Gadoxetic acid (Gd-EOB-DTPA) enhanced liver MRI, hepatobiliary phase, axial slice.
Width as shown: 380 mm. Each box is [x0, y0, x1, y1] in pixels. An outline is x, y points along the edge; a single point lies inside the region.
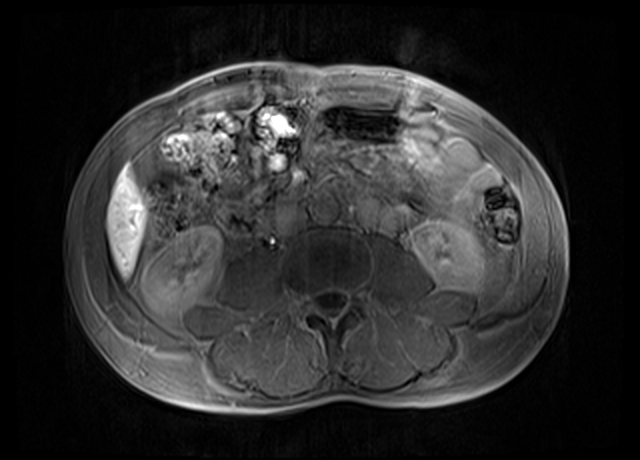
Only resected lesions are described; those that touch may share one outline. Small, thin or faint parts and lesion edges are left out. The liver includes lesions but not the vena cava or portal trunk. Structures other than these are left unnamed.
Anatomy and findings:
- Liver: outline 124,170 127,177 131,180 143,208 139,247 137,248 133,267 127,275 120,271 116,263 112,244 110,243 110,234 108,233 110,200 112,199 116,182
- Right back muscle group (paraspinal): outline 278,316 285,318 282,336 297,332 311,340 319,358 315,375 305,385 273,397 255,389 239,395 216,389 204,375 206,348 216,338 232,334 253,336 263,332 269,340
- Left back muscle group (paraspinal): outline 362,322 413,322 425,324 428,328 441,328 449,340 449,353 433,369 412,373 409,379 393,389 356,385 340,371 340,364 346,359 346,336
This slice passes through no resected lesion.